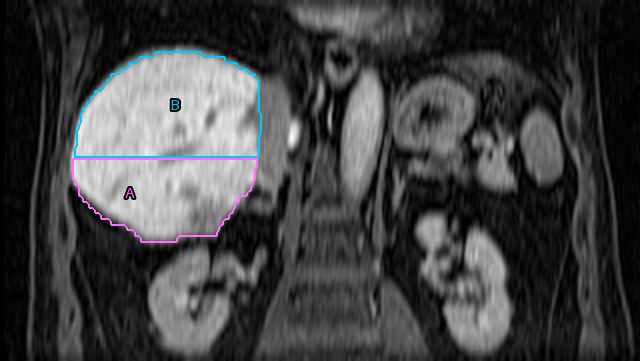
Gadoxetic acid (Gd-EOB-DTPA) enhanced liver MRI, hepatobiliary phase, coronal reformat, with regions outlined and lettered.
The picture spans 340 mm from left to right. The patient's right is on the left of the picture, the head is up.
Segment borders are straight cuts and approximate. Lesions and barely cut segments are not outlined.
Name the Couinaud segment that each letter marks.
A: Couinaud segment VI
B: Couinaud segment VII